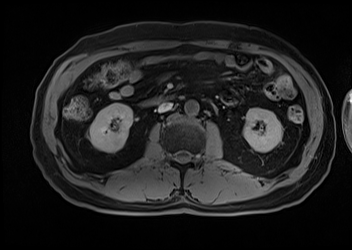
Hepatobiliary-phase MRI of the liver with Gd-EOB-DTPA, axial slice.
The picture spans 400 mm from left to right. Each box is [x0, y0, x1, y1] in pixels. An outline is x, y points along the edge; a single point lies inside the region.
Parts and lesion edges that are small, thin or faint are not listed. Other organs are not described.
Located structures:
- Right paraspinal muscle group (erector spinae): outline 148,168 177,170 178,186 173,188 169,195 164,198 146,198 143,200 122,198 111,193 107,189 107,183 110,179 125,173 137,173
- Left paraspinal muscle group (erector spinae): outline 189,169 200,172 203,172 205,169 211,169 221,173 240,174 256,180 260,184 261,188 257,193 244,198 224,202 202,202 192,195 187,187 184,187 186,174